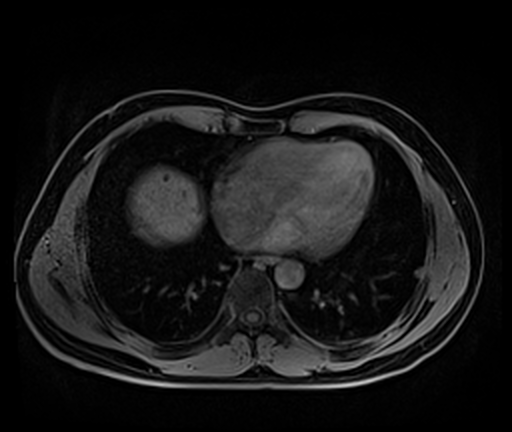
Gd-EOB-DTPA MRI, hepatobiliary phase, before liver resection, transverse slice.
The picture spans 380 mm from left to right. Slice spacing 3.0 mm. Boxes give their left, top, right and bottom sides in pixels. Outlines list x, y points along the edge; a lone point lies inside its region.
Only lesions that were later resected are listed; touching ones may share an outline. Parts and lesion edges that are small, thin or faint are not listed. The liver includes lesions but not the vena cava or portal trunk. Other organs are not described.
Findings:
- Liver: outline (150, 166) (167, 168) (193, 194) (193, 211) (197, 218) (197, 227) (189, 239) (171, 245) (154, 245) (144, 241) (132, 227) (126, 213) (128, 190) (136, 172)
No resected lesion lies on this slice.